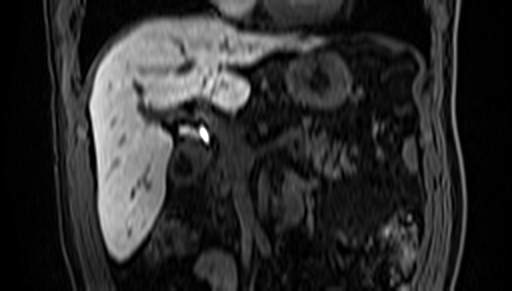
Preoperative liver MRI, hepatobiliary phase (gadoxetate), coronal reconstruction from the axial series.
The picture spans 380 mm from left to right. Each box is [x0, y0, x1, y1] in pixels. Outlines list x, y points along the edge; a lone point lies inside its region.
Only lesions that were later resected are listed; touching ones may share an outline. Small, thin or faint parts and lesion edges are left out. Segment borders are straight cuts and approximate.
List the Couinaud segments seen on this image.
Segments I, II, IV, V and VIII.
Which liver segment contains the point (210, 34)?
Segment IV (left medial section).
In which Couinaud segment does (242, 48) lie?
Segment II (left lateral section, superior).
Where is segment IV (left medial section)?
Outline 196,16 210,16 212,20 220,20 222,24 227,25 227,31 223,37 225,47 217,57 217,71 209,77 205,92 188,96 188,77 196,47.